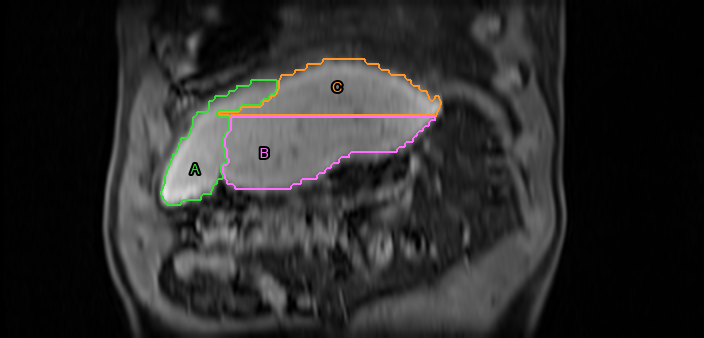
Gadoxetic acid (Gd-EOB-DTPA) enhanced liver MRI, hepatobiliary phase, coronal reformatted image, with regions outlined and lettered.
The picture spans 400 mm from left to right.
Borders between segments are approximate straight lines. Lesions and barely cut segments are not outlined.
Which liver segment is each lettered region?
A: segment IV (left medial section)
B: segment III (left lateral section, inferior)
C: segment II (left lateral section, superior)